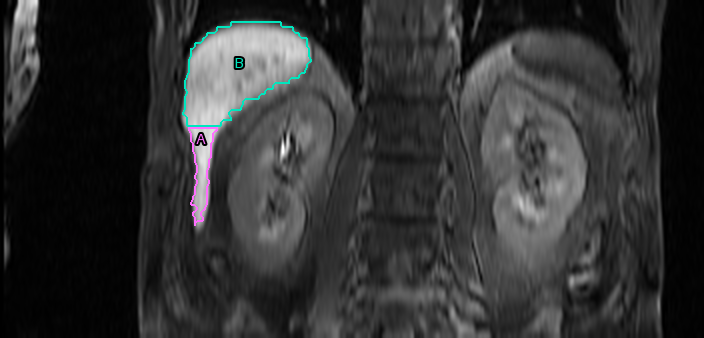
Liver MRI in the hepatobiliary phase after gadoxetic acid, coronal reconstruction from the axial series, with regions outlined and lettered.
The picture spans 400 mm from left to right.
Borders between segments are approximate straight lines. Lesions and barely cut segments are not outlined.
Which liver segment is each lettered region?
A: segment VI
B: segment VII